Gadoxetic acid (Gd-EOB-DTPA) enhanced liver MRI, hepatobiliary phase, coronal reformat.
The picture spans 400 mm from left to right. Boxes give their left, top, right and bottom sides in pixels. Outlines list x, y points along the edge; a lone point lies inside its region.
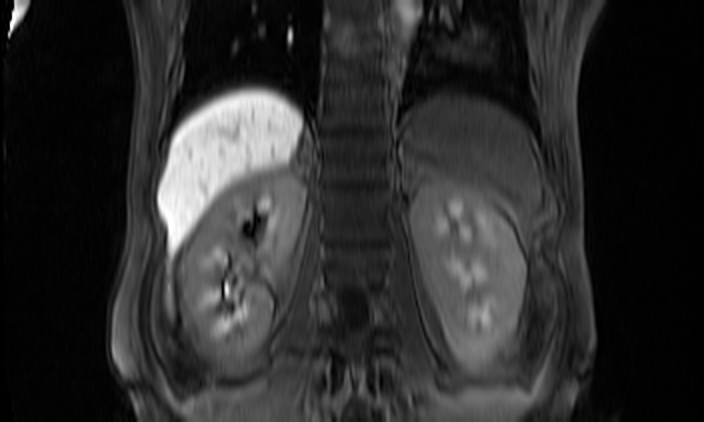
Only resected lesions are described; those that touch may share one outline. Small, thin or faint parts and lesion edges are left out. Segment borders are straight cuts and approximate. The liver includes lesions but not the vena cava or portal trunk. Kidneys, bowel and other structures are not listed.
The liver occupies outline (241, 84) (256, 84) (259, 90) (274, 90) (290, 100) (303, 117) (301, 135) (284, 173) (247, 173) (213, 201) (187, 241) (179, 244) (171, 280) (173, 315) (166, 315) (168, 233) (156, 196) (168, 162) (170, 138) (194, 106) (202, 106) (215, 95) (228, 95). The spleen occupies left=406, top=100, right=539, bottom=210.
No resected lesion lies on this slice.